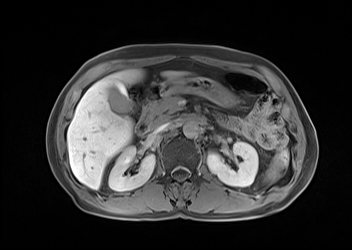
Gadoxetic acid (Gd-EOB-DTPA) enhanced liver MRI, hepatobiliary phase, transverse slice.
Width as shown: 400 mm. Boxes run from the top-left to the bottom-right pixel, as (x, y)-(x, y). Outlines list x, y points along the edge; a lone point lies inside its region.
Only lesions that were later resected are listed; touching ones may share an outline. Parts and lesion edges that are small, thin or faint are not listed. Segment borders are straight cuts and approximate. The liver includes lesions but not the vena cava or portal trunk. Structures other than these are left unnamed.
The liver lies at outline (126, 69) (143, 69) (144, 76) (136, 83) (125, 83) (121, 80) (116, 81) (106, 89) (106, 100) (113, 113) (129, 121) (131, 124) (130, 138) (129, 141) (106, 161) (102, 170) (98, 188) (93, 189) (80, 181) (72, 170) (68, 147) (68, 130) (74, 118) (77, 106) (85, 93) (102, 79) and point (165, 74). The right paraspinal muscle group lies at (105, 182)-(177, 210). The left paraspinal muscle group lies at (183, 183)-(253, 212).
No resected lesion lies on this slice.